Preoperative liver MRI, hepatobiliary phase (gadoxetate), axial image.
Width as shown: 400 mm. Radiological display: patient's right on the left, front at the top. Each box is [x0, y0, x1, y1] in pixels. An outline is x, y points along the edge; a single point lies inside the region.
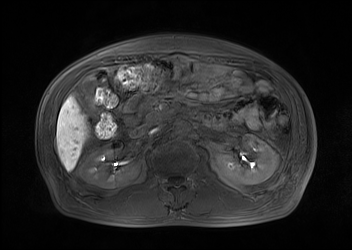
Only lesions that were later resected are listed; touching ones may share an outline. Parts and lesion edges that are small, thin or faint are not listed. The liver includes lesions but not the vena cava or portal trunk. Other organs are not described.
The liver is seen at [57, 98, 85, 170]. Right back muscle group (paraspinal): (148, 206). The left back muscle group (paraspinal) is seen at (209, 203).
No lesion that was later resected is cut by this slice.